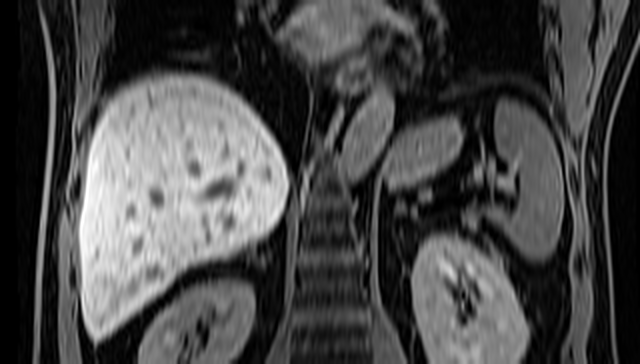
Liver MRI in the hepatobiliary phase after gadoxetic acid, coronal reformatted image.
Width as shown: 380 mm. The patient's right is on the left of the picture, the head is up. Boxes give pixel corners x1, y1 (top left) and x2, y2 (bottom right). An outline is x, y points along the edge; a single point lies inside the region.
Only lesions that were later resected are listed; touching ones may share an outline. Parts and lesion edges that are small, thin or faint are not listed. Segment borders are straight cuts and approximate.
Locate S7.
Outline 220,86 234,91 245,102 279,147 287,173 282,207 206,206 212,195 212,142 216,140 222,119.
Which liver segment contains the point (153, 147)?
S8.
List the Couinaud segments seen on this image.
S5, S6, S7 and S8.
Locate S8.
Outline 147,76 208,76 211,81 219,82 221,119 215,140 211,142 209,200 205,206 84,206 88,158 96,127 118,92 124,91 133,81 144,81.
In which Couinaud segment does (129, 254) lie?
S5.
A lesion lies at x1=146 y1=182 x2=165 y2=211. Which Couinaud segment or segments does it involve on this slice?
S8.
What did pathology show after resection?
Hepatocellular carcinoma.